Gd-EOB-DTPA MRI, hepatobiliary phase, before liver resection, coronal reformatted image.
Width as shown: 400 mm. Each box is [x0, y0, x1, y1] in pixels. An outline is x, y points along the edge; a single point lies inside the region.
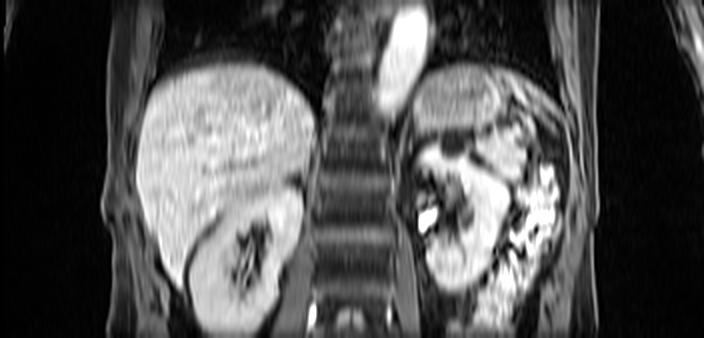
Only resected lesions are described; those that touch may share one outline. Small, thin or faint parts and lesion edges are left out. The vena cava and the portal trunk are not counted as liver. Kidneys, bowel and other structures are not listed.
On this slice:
- Liver: [136, 63, 313, 289]